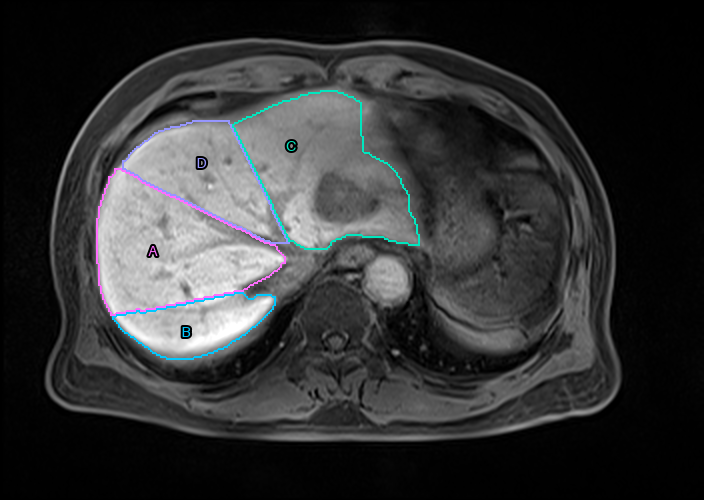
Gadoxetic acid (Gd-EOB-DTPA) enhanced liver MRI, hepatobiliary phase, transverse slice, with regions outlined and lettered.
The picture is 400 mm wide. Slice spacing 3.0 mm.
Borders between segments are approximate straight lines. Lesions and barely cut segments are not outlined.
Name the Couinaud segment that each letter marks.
A: segment VIII
B: segment VII
C: segment II
D: segment IV